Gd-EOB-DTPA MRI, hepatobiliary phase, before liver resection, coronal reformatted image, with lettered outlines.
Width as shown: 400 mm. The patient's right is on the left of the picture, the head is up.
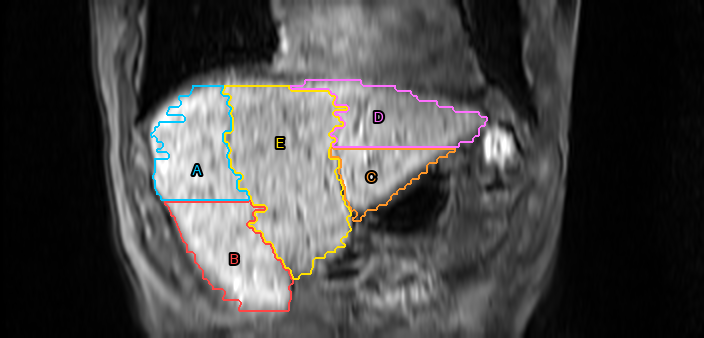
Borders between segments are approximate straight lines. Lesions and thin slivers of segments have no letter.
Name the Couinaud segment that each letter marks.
A: segment VIII
B: segment V
C: segment III
D: segment II
E: segment IV